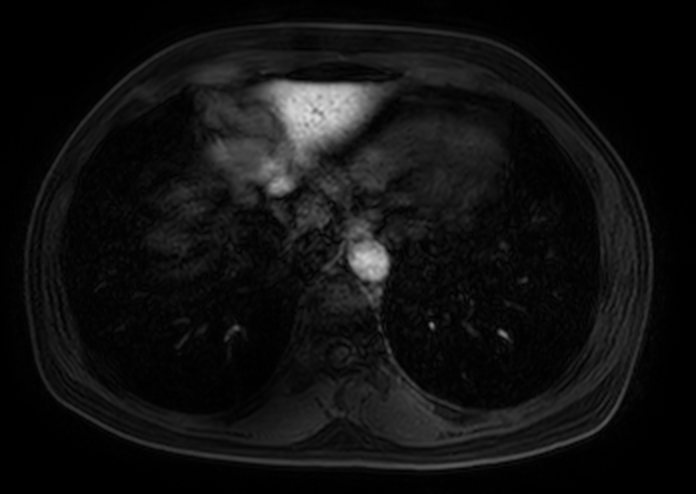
Liver MRI in the hepatobiliary phase after gadoxetic acid: 6 axial slices through the liver, ordered from head to feet.
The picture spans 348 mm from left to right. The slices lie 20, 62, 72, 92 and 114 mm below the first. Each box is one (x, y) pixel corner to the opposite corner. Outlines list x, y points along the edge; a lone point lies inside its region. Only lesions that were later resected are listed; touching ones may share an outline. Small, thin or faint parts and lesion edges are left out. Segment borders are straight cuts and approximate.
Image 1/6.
Shows S2, S4 and S8.
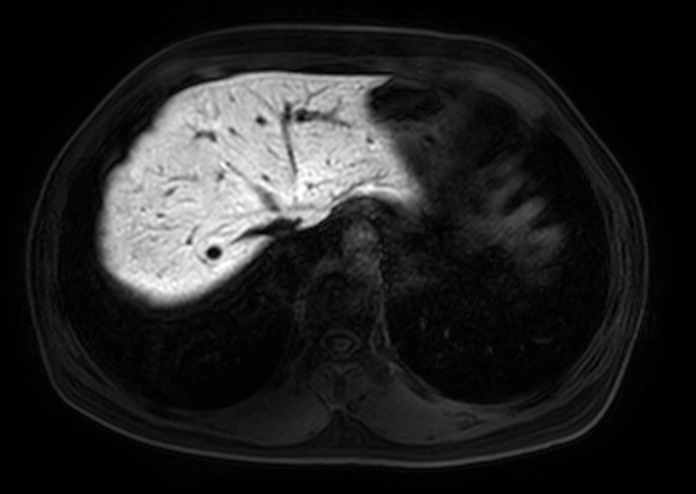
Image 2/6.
Shows S1, S2, S4, S7 and S8.
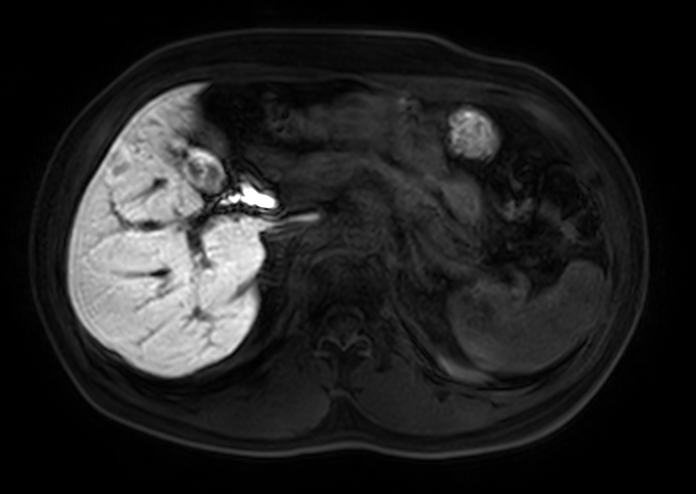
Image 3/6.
Shows S1, S4, S5 and S6. Hepatic lesion at (100, 140) to (135, 185), located in S5, 24 mm across on this slice.
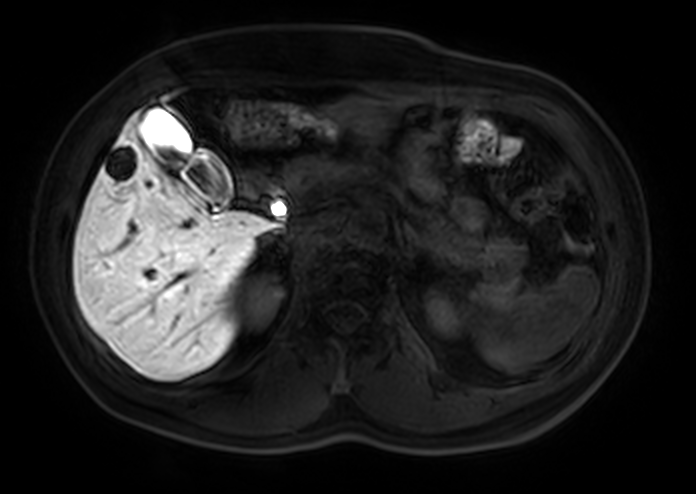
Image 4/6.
Shows S5 and S6. Hepatic lesion at (104, 140) to (143, 187), located in S5, measuring 24 mm on this slice, hypointense to the surrounding liver.
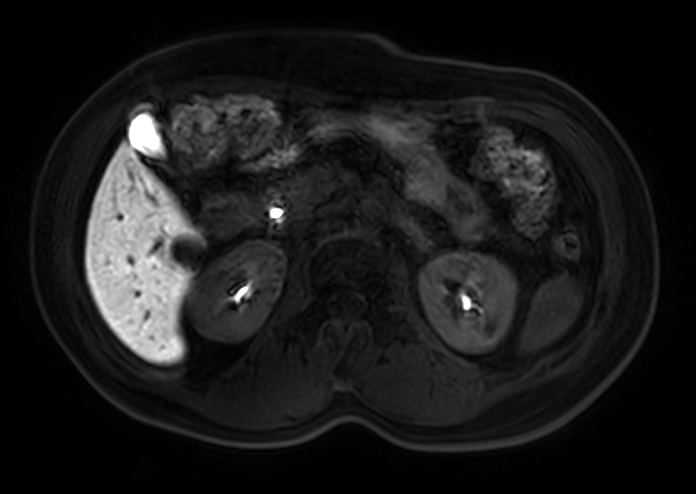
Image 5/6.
Shows S5 and S6.
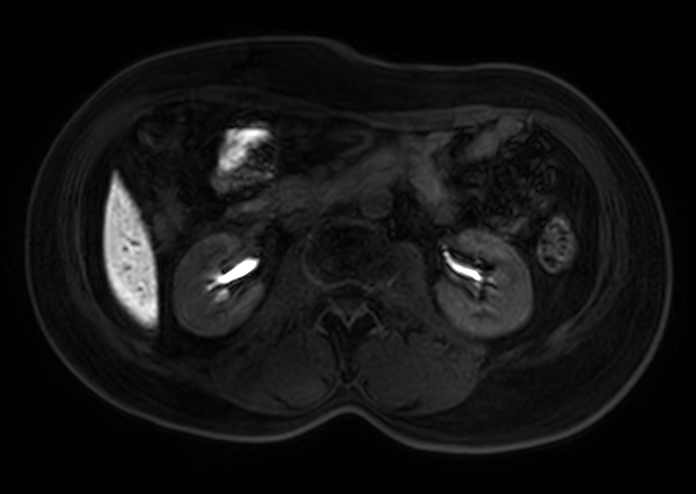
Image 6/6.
Shows the liver.
Impression: hepatic lesion in S5, up to 25 mm across; later resected. Pathology after resection: perivascular epithelioid cell neoplasms.